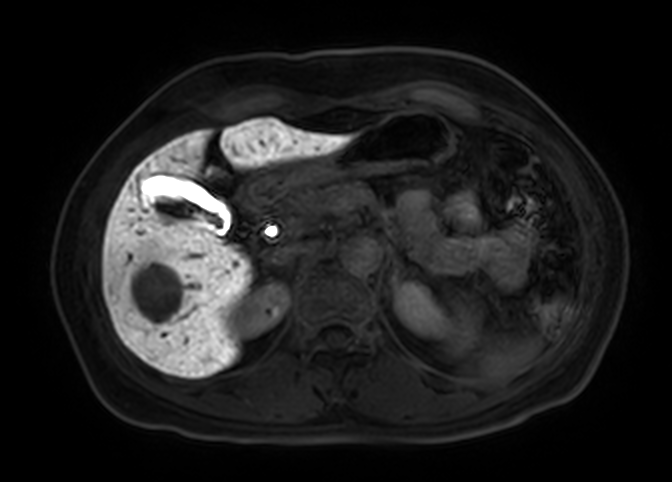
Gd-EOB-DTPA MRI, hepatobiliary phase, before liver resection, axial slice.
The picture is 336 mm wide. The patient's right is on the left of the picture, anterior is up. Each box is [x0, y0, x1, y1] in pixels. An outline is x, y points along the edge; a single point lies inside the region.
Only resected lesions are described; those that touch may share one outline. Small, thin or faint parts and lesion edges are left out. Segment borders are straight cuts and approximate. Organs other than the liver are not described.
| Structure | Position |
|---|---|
| Couinaud segment III | outline 254,118 275,118 304,132 345,136 347,141 329,153 238,165 228,159 220,145 222,132 |
| Couinaud segment IV | outline 200,130 205,130 209,137 205,144 201,169 195,175 175,171 156,171 155,173 144,173 137,181 128,177 130,172 133,172 148,156 162,146 190,132 |
| Couinaud segment V | outline 128,178 137,182 137,203 144,216 153,216 166,224 185,224 209,234 243,260 245,271 104,287 106,228 |
| Couinaud segment VI | outline 240,272 245,272 247,281 225,312 225,327 233,340 235,355 227,365 207,375 176,375 148,363 122,343 108,313 104,288 |
| focal liver lesion | outline 146,264 165,264 183,280 183,305 169,321 150,323 134,305 130,278; in Couinaud segment VI with extension into Couinaud segment V; 31 mm across on this slice; hypointense relative to the liver |